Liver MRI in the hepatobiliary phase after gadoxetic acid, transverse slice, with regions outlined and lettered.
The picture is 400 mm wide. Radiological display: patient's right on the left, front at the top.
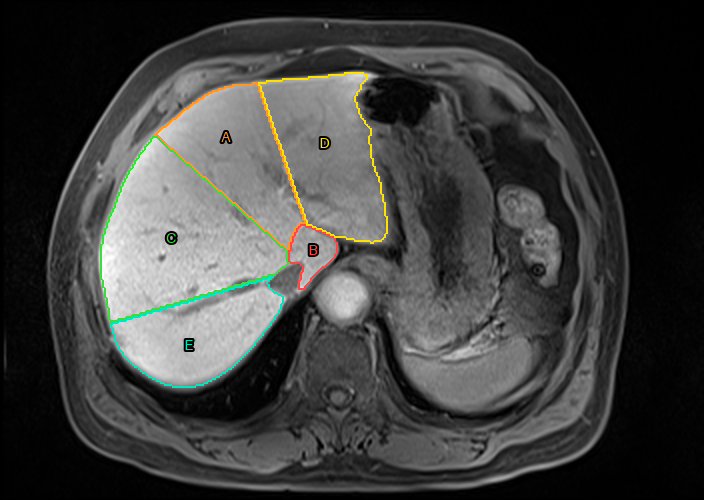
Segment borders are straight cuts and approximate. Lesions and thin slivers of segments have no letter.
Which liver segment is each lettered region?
A: segment IV
B: segment I
C: segment VIII
D: segment II
E: segment VII